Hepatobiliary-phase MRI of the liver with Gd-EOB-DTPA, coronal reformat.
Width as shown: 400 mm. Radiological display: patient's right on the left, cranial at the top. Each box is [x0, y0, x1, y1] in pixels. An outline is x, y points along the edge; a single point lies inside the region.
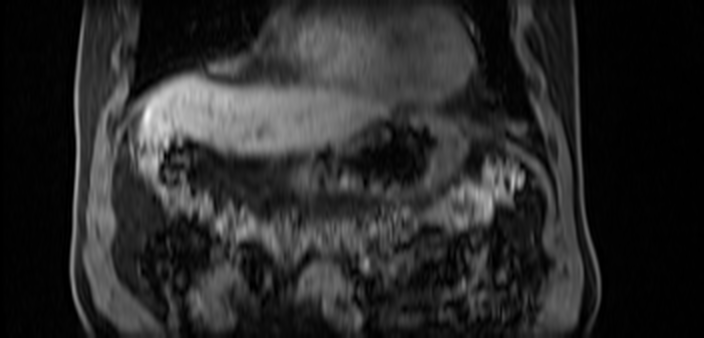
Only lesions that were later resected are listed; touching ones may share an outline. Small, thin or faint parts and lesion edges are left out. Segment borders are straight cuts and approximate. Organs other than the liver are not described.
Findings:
- Segment II: (283, 124)
- Segment IV: (185, 110)
This slice passes through no resected lesion.